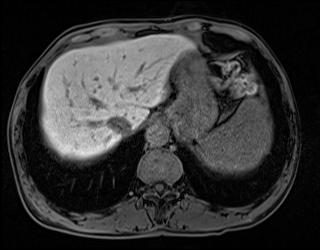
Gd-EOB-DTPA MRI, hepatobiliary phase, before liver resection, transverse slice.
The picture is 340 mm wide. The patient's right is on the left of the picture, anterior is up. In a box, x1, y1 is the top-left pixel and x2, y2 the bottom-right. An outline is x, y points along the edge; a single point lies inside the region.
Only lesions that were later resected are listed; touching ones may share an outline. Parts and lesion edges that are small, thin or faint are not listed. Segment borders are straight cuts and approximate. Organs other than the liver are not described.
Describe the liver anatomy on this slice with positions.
S1 lies at outline 122,104 131,104 145,108 148,110 148,113 136,127 133,128 124,117 115,115 114,112 116,108. S2 occupies outline 160,34 182,36 188,39 194,47 182,52 171,65 167,74 167,94 160,103 148,108 131,103 123,103 119,83 119,69 122,54 121,41. S4 is seen at outline 113,42 119,42 121,49 118,83 122,103 114,110 65,76 56,68 51,66 60,56 71,50 101,46. S7 lies at outline 103,122 106,122 107,126 116,133 119,138 103,152 86,158 69,158 63,156 50,145 44,130 44,128. S8 lies at outline 51,67 56,69 65,77 113,110 114,115 107,121 102,122 43,127 43,88 46,76.
No resected lesion lies on this slice.